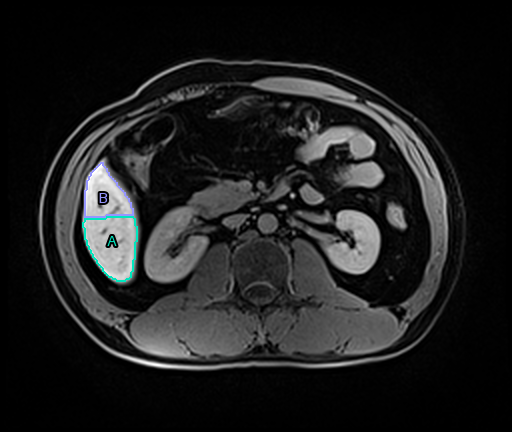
Hepatobiliary-phase MRI of the liver with Gd-EOB-DTPA, axial slice, with lettered outlines.
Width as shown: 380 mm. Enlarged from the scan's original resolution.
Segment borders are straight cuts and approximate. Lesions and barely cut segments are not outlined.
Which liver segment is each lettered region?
A: segment VI
B: segment V